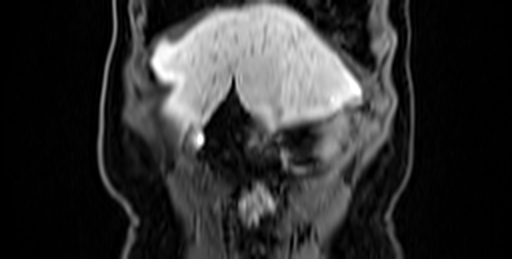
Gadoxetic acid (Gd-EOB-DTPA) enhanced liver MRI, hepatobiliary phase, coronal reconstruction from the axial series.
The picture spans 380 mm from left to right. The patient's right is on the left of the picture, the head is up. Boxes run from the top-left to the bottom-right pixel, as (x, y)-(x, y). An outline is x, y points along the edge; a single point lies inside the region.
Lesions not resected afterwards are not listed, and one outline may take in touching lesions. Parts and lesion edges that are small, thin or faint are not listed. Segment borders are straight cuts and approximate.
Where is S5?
Outline (173, 93) (173, 95) (177, 102) (177, 108) (179, 110) (179, 116) (174, 116) (174, 114) (172, 112) (168, 112) (168, 110) (166, 108) (166, 106) (168, 104) (168, 98) (170, 97).
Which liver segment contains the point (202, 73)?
S4.
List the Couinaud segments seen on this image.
S2, S3, S4, S5 and S8.
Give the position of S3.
(236, 48)-(357, 124).